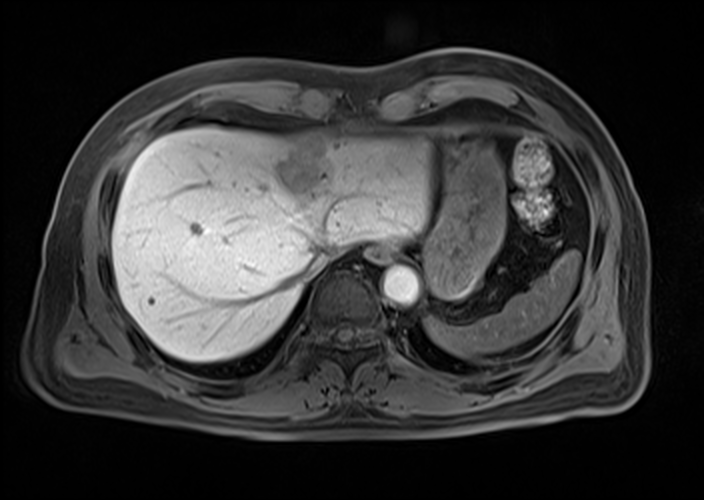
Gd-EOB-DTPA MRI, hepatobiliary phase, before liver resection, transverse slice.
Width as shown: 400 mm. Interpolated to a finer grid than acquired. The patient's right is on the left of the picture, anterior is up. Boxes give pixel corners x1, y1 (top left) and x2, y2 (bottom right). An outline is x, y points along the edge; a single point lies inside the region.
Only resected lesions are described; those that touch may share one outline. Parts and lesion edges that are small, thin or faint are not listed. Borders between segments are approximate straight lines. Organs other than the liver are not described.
Segment 2: outline 318,136 334,140 421,140 429,148 427,219 421,231 415,237 358,241 347,247 326,243. Segment 4 is seen at outline 188,128 247,132 280,142 295,142 304,134 315,134 325,245 317,251 306,247 146,149 158,138. Segment 7 is seen at outline 288,278 301,278 303,283 299,286 295,305 281,325 259,345 239,355 213,361 188,361 170,355 146,335 122,301. Segment 8 occupies outline 144,150 153,152 313,250 315,253 303,268 301,277 120,299 112,263 112,226 120,190 130,166. The hepatic lesion is seen at outline 304,134 315,134 323,144 319,177 305,193 294,195 276,181 274,170 280,160 294,151 296,140, in segment 4, longest diameter 36 mm here, hypointense relative to the liver.